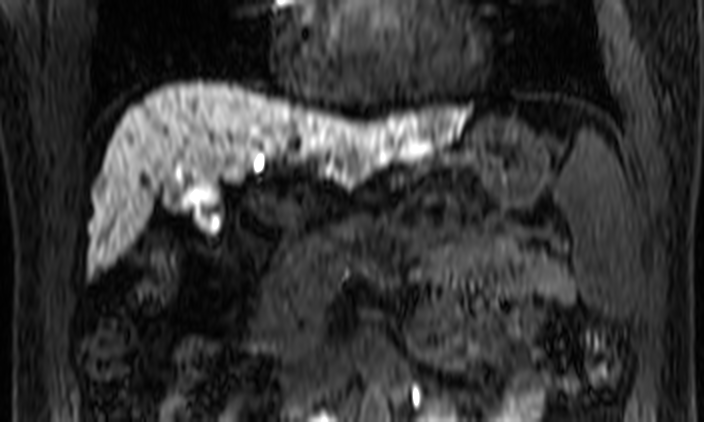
Gadoxetic acid (Gd-EOB-DTPA) enhanced liver MRI, hepatobiliary phase, coronal reformat.
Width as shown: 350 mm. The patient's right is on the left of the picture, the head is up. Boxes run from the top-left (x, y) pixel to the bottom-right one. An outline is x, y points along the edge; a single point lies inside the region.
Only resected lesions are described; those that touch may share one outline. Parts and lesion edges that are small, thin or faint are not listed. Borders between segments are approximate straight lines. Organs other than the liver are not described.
Segment II (left lateral section, superior) lies at (286, 109) to (469, 164). Segment III (left lateral section, inferior) lies at (326, 165) to (373, 184). Segment IV (left medial section) lies at (212, 80) to (295, 176). Segment V (right anterior section, inferior) lies at (88, 185) to (151, 268). Segment VIII (right anterior section, superior): (98, 80) to (221, 184).
No resected lesion lies on this slice.